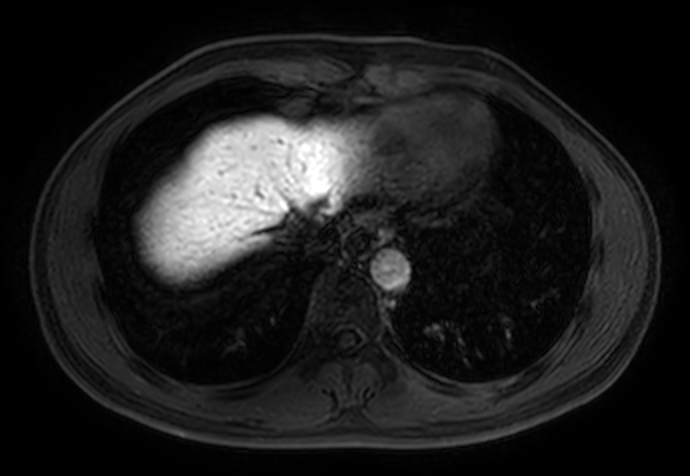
Preoperative liver MRI, hepatobiliary phase (gadoxetate), axial slice.
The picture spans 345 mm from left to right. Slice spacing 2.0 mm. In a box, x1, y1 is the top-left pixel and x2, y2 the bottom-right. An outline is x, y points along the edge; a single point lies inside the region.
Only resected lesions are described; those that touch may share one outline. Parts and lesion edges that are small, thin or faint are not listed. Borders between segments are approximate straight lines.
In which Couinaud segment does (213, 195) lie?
Segment VIII.
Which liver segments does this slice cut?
Segments II, IV, VII and VIII.